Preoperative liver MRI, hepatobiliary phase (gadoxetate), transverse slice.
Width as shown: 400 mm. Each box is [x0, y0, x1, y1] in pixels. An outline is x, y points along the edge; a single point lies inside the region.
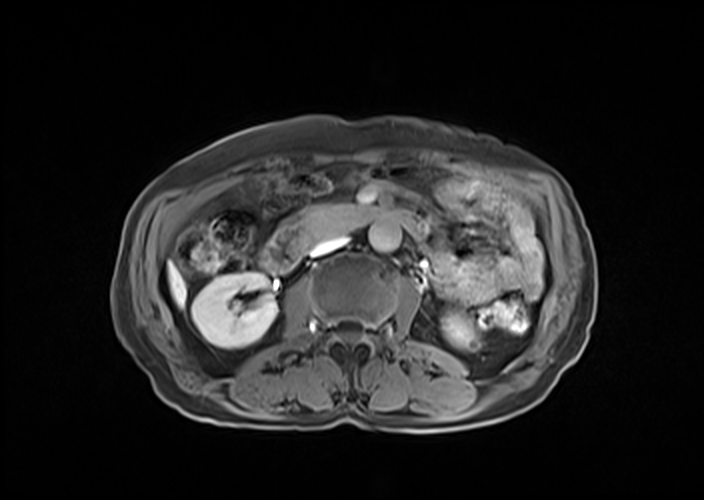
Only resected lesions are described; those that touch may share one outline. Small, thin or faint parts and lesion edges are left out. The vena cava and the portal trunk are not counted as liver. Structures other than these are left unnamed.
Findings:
- Liver: outline 168,260 173,262 175,269 183,278 183,283 185,284 185,305 183,307 180,307 176,303 176,300 172,295 172,290 170,289 170,270 168,269
- Right paraspinal musculature: outline 324,356 341,368 343,376 341,389 331,394 333,405 329,409 291,401 284,401 281,407 246,407 230,395 234,380 252,374 281,374 288,366 299,366 302,358 315,362
- Left paraspinal musculature: outline 382,358 399,364 404,372 415,362 432,378 467,380 475,388 475,397 451,413 424,413 409,405 387,411 374,409 370,392 362,387 362,368